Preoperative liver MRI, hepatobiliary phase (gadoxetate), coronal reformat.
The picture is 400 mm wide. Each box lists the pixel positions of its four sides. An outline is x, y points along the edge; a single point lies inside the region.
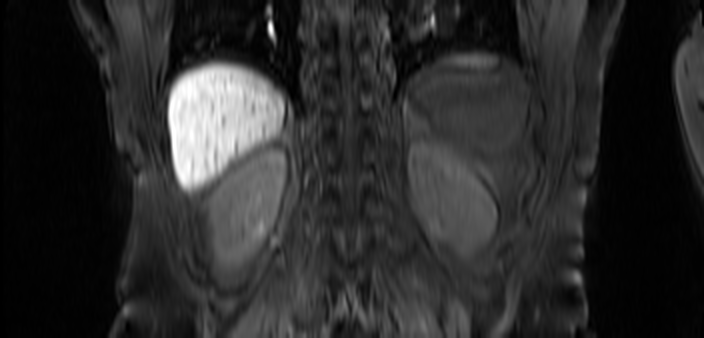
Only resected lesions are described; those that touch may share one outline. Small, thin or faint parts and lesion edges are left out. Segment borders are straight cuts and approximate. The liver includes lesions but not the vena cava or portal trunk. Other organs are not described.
The liver is seen at left=168, top=63, right=283, bottom=189. The spleen lies at left=414, top=63, right=523, bottom=168.
This slice passes through no resected lesion.